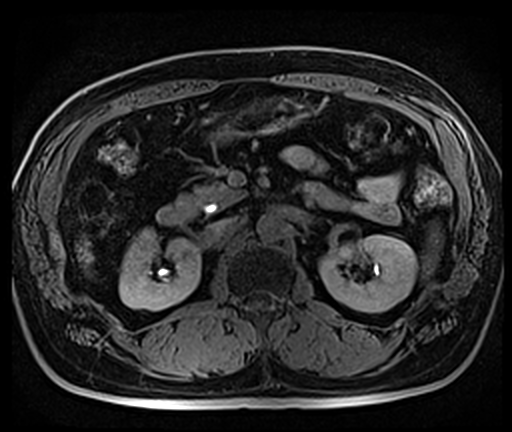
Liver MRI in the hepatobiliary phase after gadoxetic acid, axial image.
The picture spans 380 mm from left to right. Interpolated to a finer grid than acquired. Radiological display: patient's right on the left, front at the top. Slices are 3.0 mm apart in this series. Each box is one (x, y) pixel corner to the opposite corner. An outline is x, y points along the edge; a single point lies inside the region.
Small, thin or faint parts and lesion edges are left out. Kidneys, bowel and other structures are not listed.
On this slice:
- Spleen: (424, 224) to (443, 273)
- Right paraspinal muscle group (erector spinae): (140, 316) to (255, 375)
- Left paraspinal muscle group (erector spinae): (266, 320) to (381, 375)